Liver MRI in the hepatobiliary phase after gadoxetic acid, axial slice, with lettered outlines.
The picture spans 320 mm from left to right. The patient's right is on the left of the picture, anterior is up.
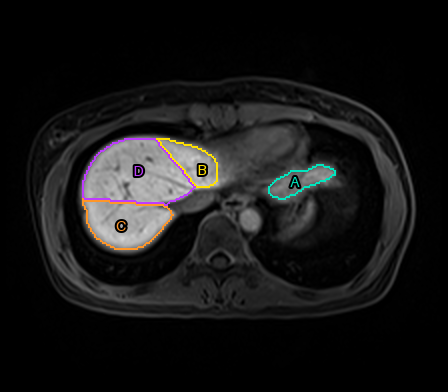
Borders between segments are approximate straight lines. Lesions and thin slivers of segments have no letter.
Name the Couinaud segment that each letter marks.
A: S2
B: S4
C: S7
D: S8